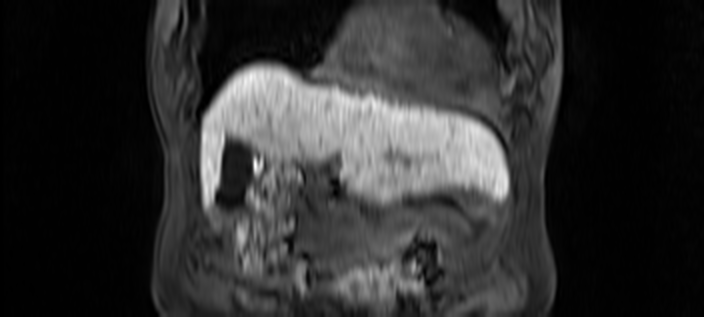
Preoperative liver MRI, hepatobiliary phase (gadoxetate), coronal reformat.
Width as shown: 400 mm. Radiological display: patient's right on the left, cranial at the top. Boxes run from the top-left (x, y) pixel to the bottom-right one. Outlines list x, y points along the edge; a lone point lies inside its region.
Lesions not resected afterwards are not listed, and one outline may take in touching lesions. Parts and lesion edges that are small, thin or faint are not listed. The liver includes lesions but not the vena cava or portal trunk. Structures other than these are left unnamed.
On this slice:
- Liver: (200, 63) to (509, 209)
No lesion that was later resected is cut by this slice.